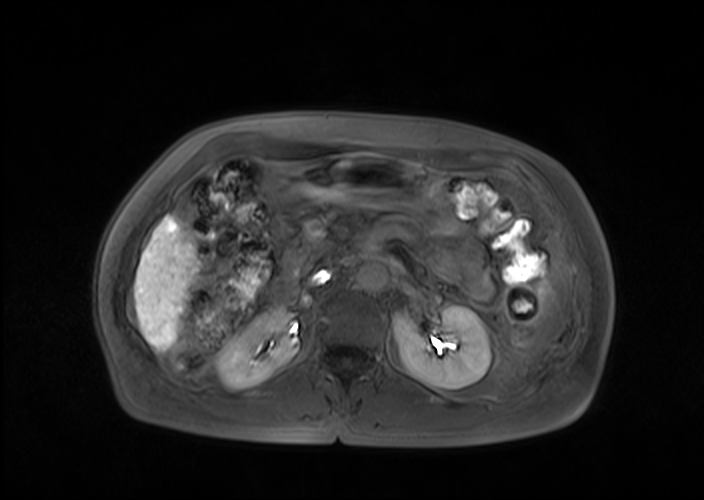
Liver MRI in the hepatobiliary phase after gadoxetic acid, axial slice.
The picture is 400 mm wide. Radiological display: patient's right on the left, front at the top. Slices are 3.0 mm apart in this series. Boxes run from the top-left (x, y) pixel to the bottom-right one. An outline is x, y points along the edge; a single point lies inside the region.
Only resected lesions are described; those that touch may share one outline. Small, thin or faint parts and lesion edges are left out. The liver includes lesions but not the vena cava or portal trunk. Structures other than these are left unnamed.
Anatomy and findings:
- Liver: (136, 214) to (193, 349)
- Right paraspinal musculature: (296, 396)
- Left paraspinal musculature: (392, 403)